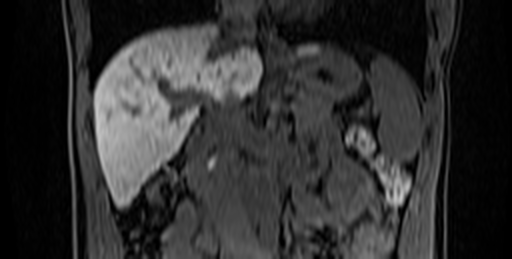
Preoperative liver MRI, hepatobiliary phase (gadoxetate), coronal reformatted image.
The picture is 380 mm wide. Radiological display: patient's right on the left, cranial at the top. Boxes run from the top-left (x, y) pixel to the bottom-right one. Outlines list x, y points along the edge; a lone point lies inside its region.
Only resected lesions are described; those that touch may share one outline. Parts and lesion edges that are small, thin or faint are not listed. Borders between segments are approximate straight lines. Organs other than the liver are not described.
Segment I (caudate lobe): outline 246,45 251,49 257,49 261,61 261,75 255,91 247,92 244,96 215,96 216,82 224,61 230,61. Segment II (left lateral section, superior) occupies outline 302,45 317,45 319,51 314,56 303,56 300,51. Segment V (right anterior section, inferior) lies at outline 95,93 165,93 165,99 173,106 174,113 181,113 183,109 197,110 179,148 166,161 159,163 141,183 127,205 116,205 102,168 96,140. Segment VIII (right anterior section, superior) lies at outline 177,24 213,25 215,35 209,55 221,57 223,61 213,92 203,92 200,88 185,88 182,92 96,92 106,65 120,49 145,32 175,28.
This slice passes through no resected lesion.